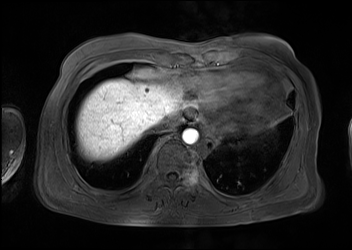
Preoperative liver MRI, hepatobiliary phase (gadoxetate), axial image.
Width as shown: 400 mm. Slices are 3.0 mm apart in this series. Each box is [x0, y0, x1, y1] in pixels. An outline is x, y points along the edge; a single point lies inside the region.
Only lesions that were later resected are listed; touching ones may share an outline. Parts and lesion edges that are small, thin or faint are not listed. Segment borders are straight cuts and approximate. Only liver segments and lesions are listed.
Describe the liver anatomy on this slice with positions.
Segment II lies at [167, 91, 177, 111]. Segment IV lies at outline 120,79 131,83 154,84 164,87 166,91 168,112 160,118 126,87 119,80. Segment VII occupies [79, 134, 139, 159]. Segment VIII lies at outline 114,80 118,80 159,119 140,133 79,137 77,119 85,100 97,87 105,82.
This slice passes through no resected lesion.